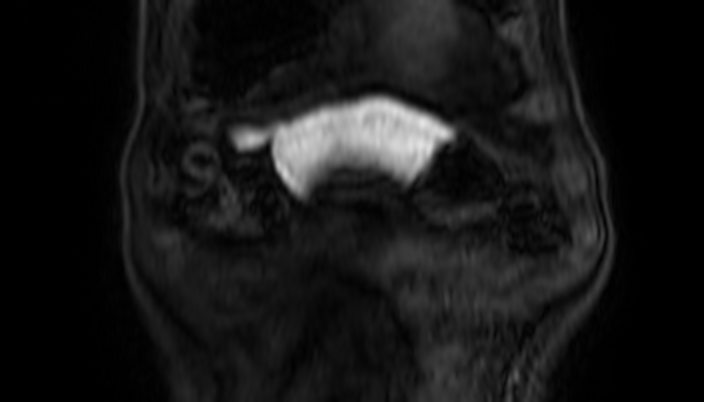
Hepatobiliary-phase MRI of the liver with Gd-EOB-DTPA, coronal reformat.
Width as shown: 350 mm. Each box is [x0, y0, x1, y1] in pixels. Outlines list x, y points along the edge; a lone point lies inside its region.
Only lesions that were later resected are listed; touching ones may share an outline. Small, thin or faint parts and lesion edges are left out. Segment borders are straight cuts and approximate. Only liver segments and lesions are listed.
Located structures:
- Segment II: [294, 96, 439, 124]
- Segment III: [274, 124, 449, 192]